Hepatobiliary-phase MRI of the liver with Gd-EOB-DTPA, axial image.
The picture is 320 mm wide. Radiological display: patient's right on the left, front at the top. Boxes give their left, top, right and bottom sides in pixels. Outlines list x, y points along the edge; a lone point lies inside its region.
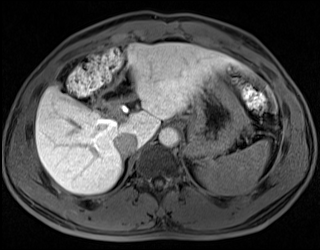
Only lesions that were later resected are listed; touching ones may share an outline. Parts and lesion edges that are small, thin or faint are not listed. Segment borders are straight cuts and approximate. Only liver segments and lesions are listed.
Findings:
- Segment I: outline (142, 110) (159, 119) (160, 122) (153, 134) (143, 144) (138, 146) (137, 138) (133, 134) (121, 132) (119, 128) (127, 121) (130, 115)
- Segment III: outline (134, 43) (146, 45) (159, 43) (191, 44) (221, 53) (236, 61) (236, 63) (228, 63) (222, 68) (213, 71) (202, 81) (180, 110) (168, 117) (160, 119) (143, 109) (142, 100) (137, 92) (136, 81) (128, 60) (128, 47)
- Segment VII: outline (37, 112) (112, 137) (112, 144) (120, 161) (119, 171) (115, 181) (105, 190) (90, 193) (75, 192) (60, 184) (46, 168) (38, 152) (36, 142)
- Segment VIII: outline (52, 86) (57, 87) (61, 93) (97, 114) (100, 119) (111, 122) (118, 129) (117, 134) (113, 137) (38, 112) (39, 104) (45, 91)
No resected lesion lies on this slice.